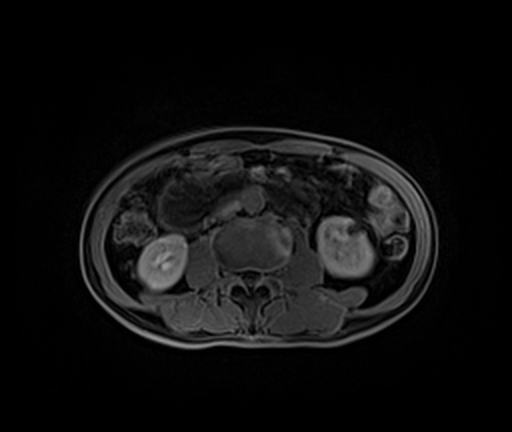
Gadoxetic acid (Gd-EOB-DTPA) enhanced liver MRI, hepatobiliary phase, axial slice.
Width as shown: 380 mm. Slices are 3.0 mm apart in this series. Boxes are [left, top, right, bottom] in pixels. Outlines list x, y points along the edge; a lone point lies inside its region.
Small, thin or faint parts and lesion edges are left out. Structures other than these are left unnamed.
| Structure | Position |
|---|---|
| right paraspinal musculature | [162, 280, 241, 333] |
| left paraspinal musculature | [262, 286, 345, 333] |